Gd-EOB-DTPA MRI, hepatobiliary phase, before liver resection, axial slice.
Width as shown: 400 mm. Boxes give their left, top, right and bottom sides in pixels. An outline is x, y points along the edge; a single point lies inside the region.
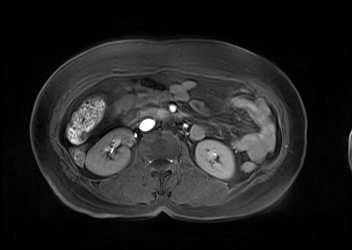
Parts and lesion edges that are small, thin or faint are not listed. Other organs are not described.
Right paraspinal muscle group: left=99, top=173, right=158, bottom=204. The left paraspinal muscle group lies at left=166, top=175, right=229, bottom=205.